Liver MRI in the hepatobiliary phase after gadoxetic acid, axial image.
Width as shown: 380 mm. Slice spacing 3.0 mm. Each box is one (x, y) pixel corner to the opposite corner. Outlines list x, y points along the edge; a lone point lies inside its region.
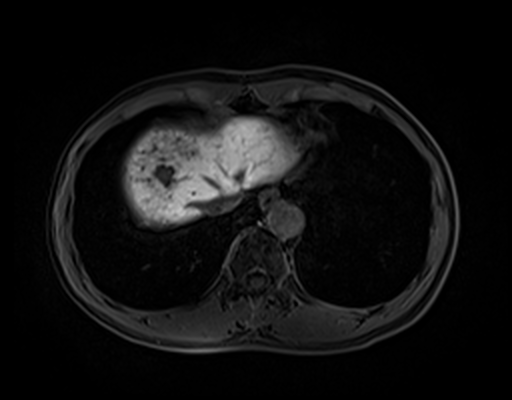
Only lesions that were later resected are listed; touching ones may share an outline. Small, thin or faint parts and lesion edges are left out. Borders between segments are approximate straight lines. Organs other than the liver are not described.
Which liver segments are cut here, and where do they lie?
Segment II occupies outline 236,118 257,118 277,128 297,146 295,163 275,179 260,181 249,187 240,185 240,150 230,127 230,122. Segment IV lies at outline 228,124 239,150 241,166 239,187 233,191 222,191 175,153 148,137 152,132 162,130 181,130 211,136. Segment VII is seen at outline 140,208 145,208 146,210 179,210 180,208 193,208 197,213 187,219 180,219 179,221 164,221 162,223 161,221 148,221 147,219 144,219 144,216 140,213. Segment VIII occupies outline 146,136 217,186 219,193 211,199 196,201 191,207 138,207 128,193 126,174 132,150. The focal liver lesion is seen at (152, 164) to (173, 189), lying in segment VIII, 20 mm across on this slice, hypointense relative to the liver.